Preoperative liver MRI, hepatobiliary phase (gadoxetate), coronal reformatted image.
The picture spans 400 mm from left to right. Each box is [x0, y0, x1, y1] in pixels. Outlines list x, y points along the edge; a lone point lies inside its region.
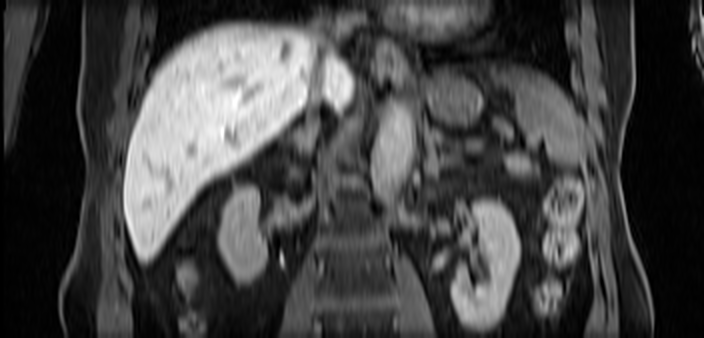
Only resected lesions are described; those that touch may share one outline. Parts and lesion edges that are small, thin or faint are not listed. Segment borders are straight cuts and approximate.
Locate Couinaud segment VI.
Outline 130,143 263,143 263,146 232,173 221,173 218,179 206,179 197,199 191,200 181,212 159,252 146,263 139,263 122,204.
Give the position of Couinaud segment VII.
Outline 221,21 282,26 308,37 315,48 313,67 295,75 309,85 307,104 266,142 130,142 164,59 206,56 172,48.
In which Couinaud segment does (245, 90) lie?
Couinaud segment VII.
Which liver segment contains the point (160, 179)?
Couinaud segment VI.
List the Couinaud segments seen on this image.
Couinaud segments I, VI and VII.